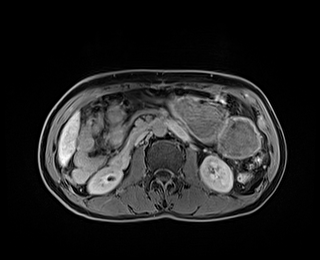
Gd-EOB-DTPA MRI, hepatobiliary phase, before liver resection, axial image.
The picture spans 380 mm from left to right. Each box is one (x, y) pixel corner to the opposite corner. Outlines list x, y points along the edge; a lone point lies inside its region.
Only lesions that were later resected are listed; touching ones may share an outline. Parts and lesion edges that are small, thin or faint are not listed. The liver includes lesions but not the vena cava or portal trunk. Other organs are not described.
On this slice:
- Liver: outline 77,111 79,112 79,125 75,139 75,148 66,166 64,167 59,162 58,142 65,125
- Right paraspinal muscle group (erector spinae): outline 133,187 143,188 146,194 151,189 159,193 160,202 156,206 155,211 136,212 130,210 124,214 106,214 96,211 88,206 88,202 92,198 106,197 109,195 118,197 122,192
- Left paraspinal muscle group (erector spinae): outline 183,189 195,189 205,193 209,197 228,196 236,202 236,205 229,210 201,215 195,215 193,212 174,211 172,206 167,202 167,196 170,191 180,196
This slice passes through no resected lesion.